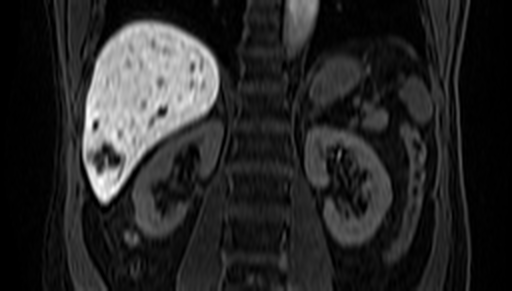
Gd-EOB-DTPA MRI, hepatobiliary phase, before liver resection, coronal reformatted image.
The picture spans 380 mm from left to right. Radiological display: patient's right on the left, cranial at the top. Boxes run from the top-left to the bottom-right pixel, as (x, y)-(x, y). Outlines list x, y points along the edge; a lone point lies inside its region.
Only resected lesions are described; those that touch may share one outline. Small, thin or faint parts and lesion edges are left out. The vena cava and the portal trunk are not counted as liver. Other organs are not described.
Liver: outline (137, 20) (172, 24) (204, 44) (217, 65) (217, 91) (203, 116) (181, 124) (151, 144) (117, 187) (115, 196) (101, 201) (88, 172) (90, 166) (84, 164) (86, 102) (102, 49) (117, 32). The spleen lies at outline (406, 77) (421, 77) (433, 106) (427, 120) (416, 120) (402, 95). Hepatic lesion 1 is seen at outline (103, 141) (113, 142) (115, 148) (123, 154) (125, 164) (122, 169) (108, 169) (106, 173) (97, 177) (92, 162) (88, 160) (88, 154) (94, 146) (100, 146), measuring 29 mm on this slice, hypointense to the surrounding liver. Hepatic lesion 2 is seen at outline (93, 117) (99, 118) (99, 128) (97, 132) (92, 132) (92, 118), measuring 12 mm on this slice, darker than the surrounding parenchyma.